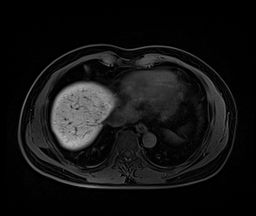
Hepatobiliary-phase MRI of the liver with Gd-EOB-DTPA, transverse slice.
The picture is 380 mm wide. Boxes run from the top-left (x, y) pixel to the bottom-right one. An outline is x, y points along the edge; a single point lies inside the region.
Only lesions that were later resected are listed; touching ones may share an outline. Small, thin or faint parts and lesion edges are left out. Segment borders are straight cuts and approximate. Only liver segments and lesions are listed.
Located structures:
- Segment 2: outline 96,84 107,90 114,99 113,105 109,112
- Segment 4: outline 82,82 94,83 95,84 103,100 103,102 108,111 107,114 83,102 81,102 76,99 74,99 69,96 67,96 61,93 61,92 67,87 76,83 81,83
- Segment 7: outline 97,124 100,124 100,128 94,137 88,143 76,148 69,148 64,146 60,142 55,133
- Segment 8: outline 60,93 83,103 107,115 100,123 55,132 52,128 51,115 54,102